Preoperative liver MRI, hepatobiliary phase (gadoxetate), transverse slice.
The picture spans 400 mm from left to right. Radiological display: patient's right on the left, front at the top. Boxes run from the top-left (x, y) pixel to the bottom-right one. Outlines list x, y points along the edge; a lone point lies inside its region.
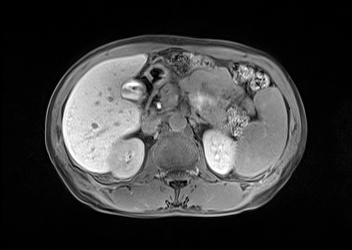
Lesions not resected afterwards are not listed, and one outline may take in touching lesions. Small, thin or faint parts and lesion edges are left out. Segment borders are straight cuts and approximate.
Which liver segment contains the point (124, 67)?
S4.
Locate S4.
Outline 139,54 146,54 146,60 143,66 137,73 131,74 123,80 102,64 105,61 111,59.
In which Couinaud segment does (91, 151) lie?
S6.
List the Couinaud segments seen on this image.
S4, S5 and S6.
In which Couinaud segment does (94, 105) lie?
S5.